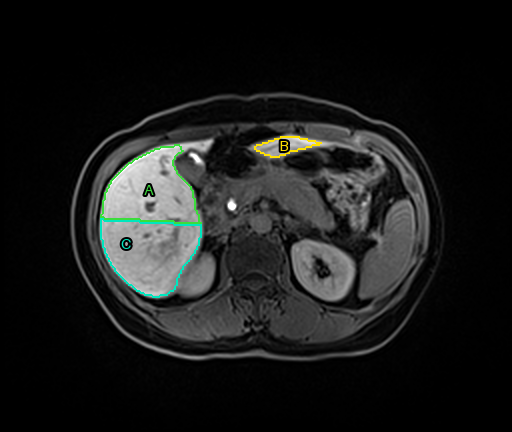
Gd-EOB-DTPA MRI, hepatobiliary phase, before liver resection, axial image, with regions outlined and lettered.
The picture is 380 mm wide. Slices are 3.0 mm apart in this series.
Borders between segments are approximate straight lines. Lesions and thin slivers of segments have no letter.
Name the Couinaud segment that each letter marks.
A: segment V
B: segment III
C: segment VI